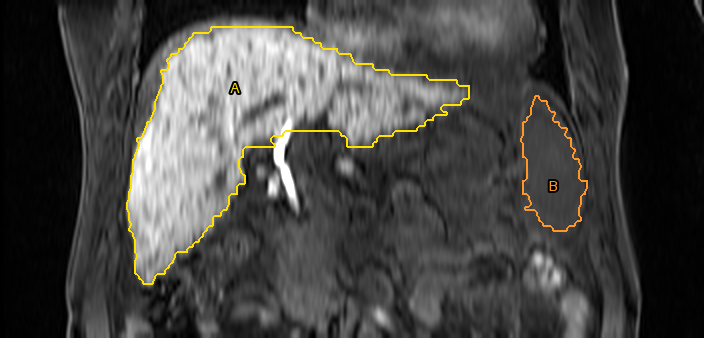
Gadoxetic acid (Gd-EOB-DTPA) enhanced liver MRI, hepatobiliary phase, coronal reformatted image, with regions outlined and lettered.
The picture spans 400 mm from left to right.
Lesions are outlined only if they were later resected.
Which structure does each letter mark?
A: liver
B: spleen